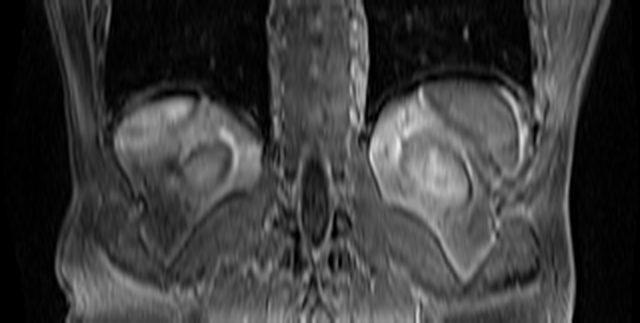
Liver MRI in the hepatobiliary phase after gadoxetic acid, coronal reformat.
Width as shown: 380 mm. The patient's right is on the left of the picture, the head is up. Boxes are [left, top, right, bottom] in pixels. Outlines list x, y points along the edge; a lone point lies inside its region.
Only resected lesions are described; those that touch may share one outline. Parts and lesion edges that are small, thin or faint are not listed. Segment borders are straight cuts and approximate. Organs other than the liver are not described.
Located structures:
- Segment VI (right posterior section, inferior): (145, 121)